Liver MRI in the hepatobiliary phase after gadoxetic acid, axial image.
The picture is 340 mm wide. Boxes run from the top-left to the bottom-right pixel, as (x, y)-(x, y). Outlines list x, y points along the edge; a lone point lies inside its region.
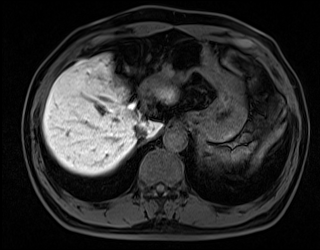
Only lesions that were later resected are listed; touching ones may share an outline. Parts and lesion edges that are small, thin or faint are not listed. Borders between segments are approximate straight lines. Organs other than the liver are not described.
Couinaud segment I occupies outline (144, 120) (150, 120) (154, 122) (158, 121) (163, 125) (163, 126) (159, 129) (158, 131) (151, 138) (147, 138) (146, 137) (147, 131) (139, 125) (139, 124). Couinaud segment IV occupies outline (105, 53) (112, 53) (114, 55) (114, 61) (110, 74) (115, 83) (127, 89) (128, 97) (125, 104) (115, 95) (112, 94) (82, 66) (82, 64) (88, 59). Couinaud segment VII is seen at outline (42, 134) (134, 134) (137, 140) (132, 146) (125, 160) (115, 169) (99, 175) (84, 175) (73, 173) (65, 168) (47, 147). Couinaud segment VIII occupies outline (80, 64) (112, 95) (134, 113) (136, 116) (134, 133) (41, 133) (44, 107) (48, 93) (55, 81) (54, 80) (69, 66) (73, 67).